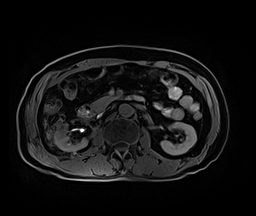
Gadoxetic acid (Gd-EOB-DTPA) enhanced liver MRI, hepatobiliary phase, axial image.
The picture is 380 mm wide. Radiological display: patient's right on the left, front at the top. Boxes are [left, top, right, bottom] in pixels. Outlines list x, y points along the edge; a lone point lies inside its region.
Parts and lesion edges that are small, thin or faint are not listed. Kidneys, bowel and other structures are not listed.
The right back muscle group (paraspinal) lies at [60, 153, 120, 175]. The left back muscle group (paraspinal) occupies [125, 154, 178, 176].